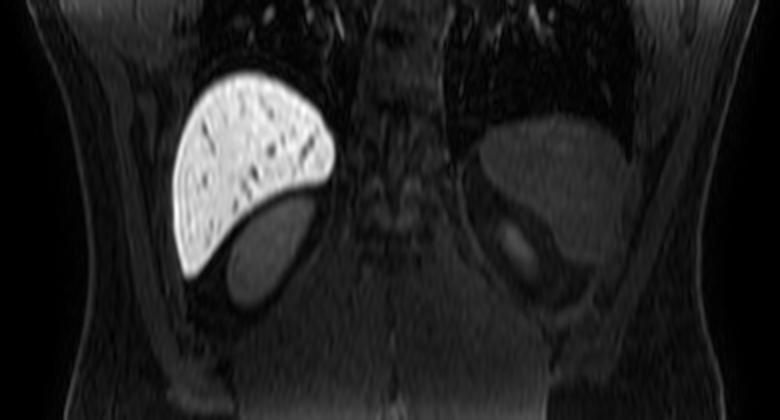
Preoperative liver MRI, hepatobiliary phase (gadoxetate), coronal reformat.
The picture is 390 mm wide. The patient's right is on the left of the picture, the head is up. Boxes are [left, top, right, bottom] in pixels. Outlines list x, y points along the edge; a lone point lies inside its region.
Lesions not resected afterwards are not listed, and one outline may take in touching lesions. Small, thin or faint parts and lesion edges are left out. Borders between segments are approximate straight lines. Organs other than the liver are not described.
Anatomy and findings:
- S6: outline 172,168 331,168 331,174 320,183 289,183 280,191 265,195 258,207 247,211 245,218 225,233 201,270 187,279 172,246 170,197 178,194 170,190
- S7: outline 227,76 254,76 280,88 287,96 304,96 297,102 321,121 333,141 335,158 331,167 172,167 182,125 192,105 207,88
No lesion that was later resected is cut by this slice.